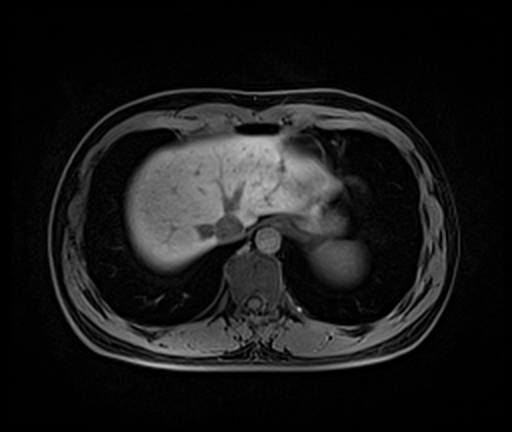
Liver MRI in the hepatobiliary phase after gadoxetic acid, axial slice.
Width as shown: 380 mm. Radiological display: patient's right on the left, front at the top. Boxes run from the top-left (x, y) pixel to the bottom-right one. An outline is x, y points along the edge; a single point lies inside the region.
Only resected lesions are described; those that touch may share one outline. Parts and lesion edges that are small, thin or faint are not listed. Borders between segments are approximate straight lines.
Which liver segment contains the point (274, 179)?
Couinaud segment II.
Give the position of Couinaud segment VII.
Outline 132,226 199,228 202,236 215,238 215,243 177,265 164,267 150,261 140,251 134,241.
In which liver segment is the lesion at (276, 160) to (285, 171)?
Couinaud segment II.
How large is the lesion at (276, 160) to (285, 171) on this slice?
About 9 mm.
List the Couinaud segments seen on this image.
Couinaud segments I, II, IV, VII and VIII.
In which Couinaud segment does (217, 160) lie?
Couinaud segment IV.
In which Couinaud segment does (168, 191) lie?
Couinaud segment VIII.